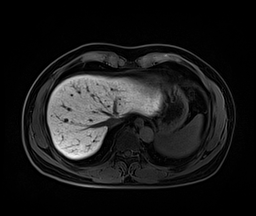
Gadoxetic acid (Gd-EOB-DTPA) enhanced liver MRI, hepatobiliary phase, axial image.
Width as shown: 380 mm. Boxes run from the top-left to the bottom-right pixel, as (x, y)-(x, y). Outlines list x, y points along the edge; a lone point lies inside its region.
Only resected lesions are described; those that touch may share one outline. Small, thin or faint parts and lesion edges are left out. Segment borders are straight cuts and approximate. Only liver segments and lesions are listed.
Segment 2 is seen at (121, 95). Segment 4 is seen at (82, 87). Segment 7: (77, 143). Segment 8: (64, 112).
This slice passes through no resected lesion.